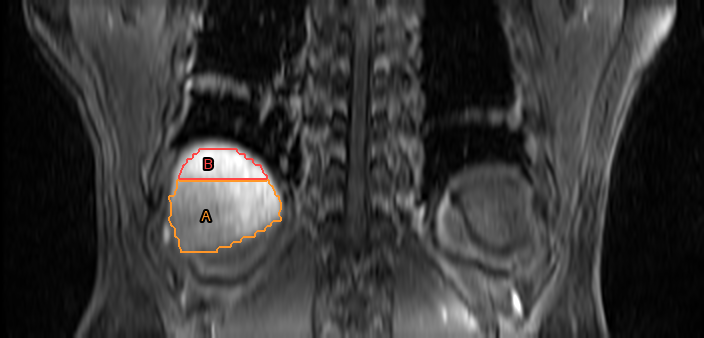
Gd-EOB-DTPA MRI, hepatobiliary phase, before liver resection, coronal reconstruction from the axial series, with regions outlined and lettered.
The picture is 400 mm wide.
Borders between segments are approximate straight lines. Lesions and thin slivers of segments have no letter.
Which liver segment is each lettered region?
A: segment VI (right posterior section, inferior)
B: segment VII (right posterior section, superior)